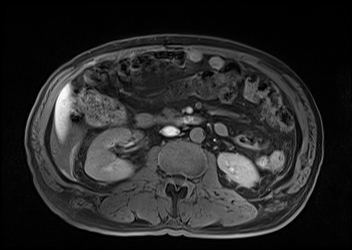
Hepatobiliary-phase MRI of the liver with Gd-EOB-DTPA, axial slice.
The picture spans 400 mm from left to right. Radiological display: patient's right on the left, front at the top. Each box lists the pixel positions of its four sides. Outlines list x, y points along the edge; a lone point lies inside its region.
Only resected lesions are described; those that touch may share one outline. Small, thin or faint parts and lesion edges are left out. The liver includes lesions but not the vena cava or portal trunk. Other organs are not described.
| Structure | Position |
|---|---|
| liver | left=55, top=86, right=69, bottom=137 |
| right paraspinal muscle group (erector spinae) | left=99, top=192, right=169, bottom=224 |
| left paraspinal muscle group (erector spinae) | left=177, top=197, right=255, bottom=228 |
This slice passes through no resected lesion.